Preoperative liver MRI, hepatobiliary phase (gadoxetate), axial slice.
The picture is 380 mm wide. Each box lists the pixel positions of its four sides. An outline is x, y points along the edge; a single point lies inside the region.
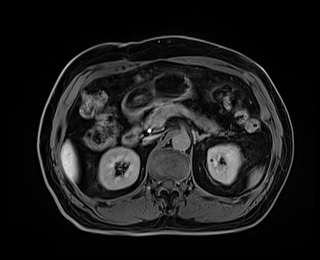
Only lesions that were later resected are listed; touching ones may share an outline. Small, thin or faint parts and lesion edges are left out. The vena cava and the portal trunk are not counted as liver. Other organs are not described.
The liver is seen at outline (66, 143) (69, 143) (75, 157) (76, 176) (73, 179) (71, 179) (67, 175) (62, 162) (62, 149). The spleen occupies outline (258, 168) (261, 168) (262, 169) (262, 173) (260, 175) (260, 177) (258, 179) (258, 181) (257, 181) (252, 186) (252, 187) (250, 187) (249, 186) (249, 184) (250, 183) (250, 177) (251, 176) (251, 174) (253, 173). Right paraspinal muscle group: outline (148, 195) (152, 198) (155, 204) (159, 200) (165, 202) (165, 206) (160, 209) (162, 212) (153, 219) (123, 222) (111, 219) (97, 210) (98, 207) (112, 208) (124, 203) (137, 201). Left paraspinal muscle group: outline (190, 194) (198, 195) (210, 202) (240, 205) (241, 207) (235, 214) (222, 219) (183, 217) (179, 214) (179, 207) (174, 206) (172, 201) (175, 198) (181, 198) (187, 203) (186, 197).
No resected lesion lies on this slice.